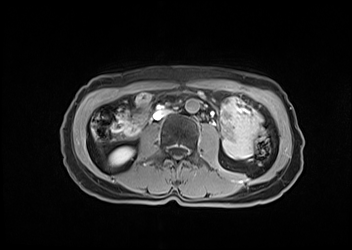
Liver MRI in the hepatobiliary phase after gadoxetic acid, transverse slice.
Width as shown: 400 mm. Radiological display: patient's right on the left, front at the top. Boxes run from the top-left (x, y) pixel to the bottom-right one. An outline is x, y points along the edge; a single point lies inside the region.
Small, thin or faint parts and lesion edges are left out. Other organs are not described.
Right back muscle group (paraspinal): outline 157,167 166,168 171,172 171,189 168,193 150,192 145,187 143,189 132,188 124,184 121,180 129,173 134,173 147,168 155,170. The left back muscle group (paraspinal) lies at outline 185,169 202,170 208,173 210,172 212,175 215,175 221,179 237,180 239,185 233,191 226,193 209,192 203,197 187,197 179,190 181,187 179,184 179,177 181,172.